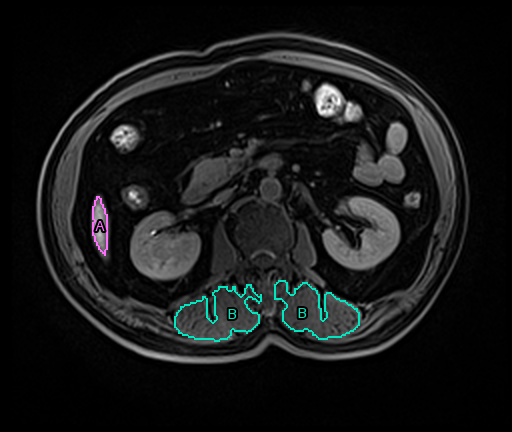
Hepatobiliary-phase MRI of the liver with Gd-EOB-DTPA, axial image, with lettered outlines.
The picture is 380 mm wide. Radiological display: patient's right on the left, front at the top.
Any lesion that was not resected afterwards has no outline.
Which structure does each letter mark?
A: liver
B: back muscle group (paraspinal)